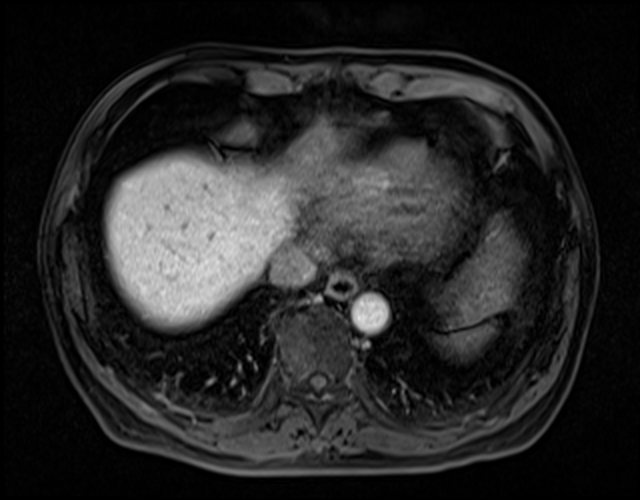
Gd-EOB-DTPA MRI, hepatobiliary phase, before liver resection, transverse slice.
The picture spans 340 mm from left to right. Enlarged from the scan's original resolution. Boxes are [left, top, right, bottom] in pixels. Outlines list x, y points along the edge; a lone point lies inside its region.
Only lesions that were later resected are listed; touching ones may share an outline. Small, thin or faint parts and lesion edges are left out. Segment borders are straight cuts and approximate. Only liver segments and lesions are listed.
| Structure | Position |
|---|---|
| segment II | outline 316,132 325,132 337,140 345,163 327,187 307,204 294,225 292,150 |
| segment IV | outline 176,152 199,156 240,180 257,180 291,156 293,229 279,251 275,255 270,253 136,167 |
| segment VII | outline 136,272 261,273 253,281 240,285 231,297 207,315 185,323 166,323 138,303 122,283 120,274 |
| segment VIII | outline 130,168 137,168 205,210 273,257 263,271 120,273 108,237 108,204 114,186 |
No lesion that was later resected is cut by this slice.